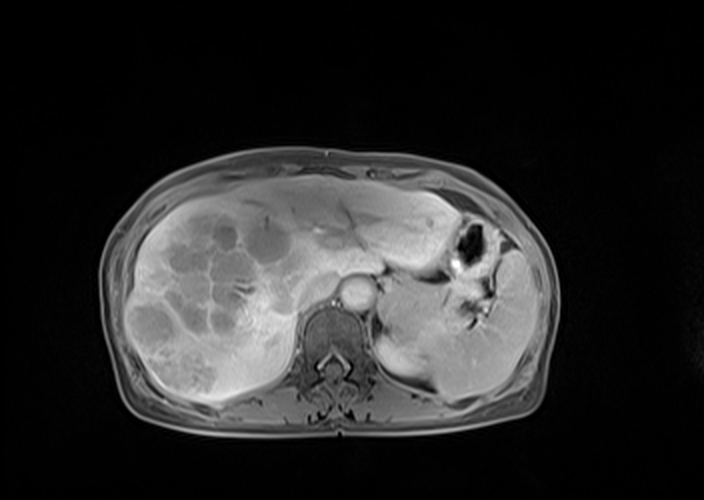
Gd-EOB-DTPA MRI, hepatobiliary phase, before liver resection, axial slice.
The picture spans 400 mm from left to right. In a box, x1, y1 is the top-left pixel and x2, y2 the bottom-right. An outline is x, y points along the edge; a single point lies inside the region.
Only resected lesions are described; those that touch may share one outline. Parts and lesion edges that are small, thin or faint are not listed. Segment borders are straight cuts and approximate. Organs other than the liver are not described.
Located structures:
- Segment I: outline 366,250 383,260 385,265 381,271 377,273 358,271 347,275 338,275 333,271 328,271 336,256 357,256
- Segment III: x1=360 y1=182 x2=461 y2=273
- Segment IV: outline 316,176 365,182 357,255 338,255
- Segment VII: outline 136,260 293,310 295,325 291,355 281,375 267,385 225,403 192,403 158,393 124,329 124,304 134,289
- Segment VIII: outline 302,176 315,176 337,255 327,271 308,283 293,300 293,309 138,259 138,250 146,234 178,206 200,196 229,196 240,188 266,180
- Liver lesion: x1=124 y1=200 x2=315 y2=401; located in segments VII and VIII; 119 mm across on this slice